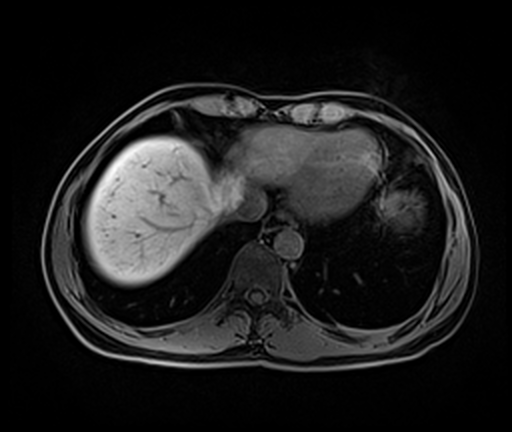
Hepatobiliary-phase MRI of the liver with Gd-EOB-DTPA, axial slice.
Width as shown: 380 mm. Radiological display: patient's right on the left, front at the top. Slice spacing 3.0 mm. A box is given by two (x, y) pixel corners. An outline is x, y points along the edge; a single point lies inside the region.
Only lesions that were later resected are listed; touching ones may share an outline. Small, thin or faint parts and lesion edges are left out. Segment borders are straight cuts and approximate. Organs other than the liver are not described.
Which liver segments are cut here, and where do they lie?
S4 occupies outline (154, 136) (179, 138) (190, 148) (197, 150) (207, 164) (207, 177) (212, 182) (222, 175) (222, 170) (227, 170) (230, 174) (235, 172) (239, 176) (237, 207) (142, 139). S7 occupies (88, 232)-(201, 281). S8 is seen at outline (138, 142) (145, 142) (213, 190) (220, 198) (231, 202) (235, 209) (222, 213) (207, 231) (86, 235) (86, 214) (90, 205) (92, 184) (98, 172) (124, 146) (133, 146).